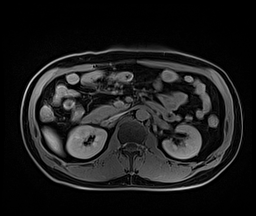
Gadoxetic acid (Gd-EOB-DTPA) enhanced liver MRI, hepatobiliary phase, transverse slice.
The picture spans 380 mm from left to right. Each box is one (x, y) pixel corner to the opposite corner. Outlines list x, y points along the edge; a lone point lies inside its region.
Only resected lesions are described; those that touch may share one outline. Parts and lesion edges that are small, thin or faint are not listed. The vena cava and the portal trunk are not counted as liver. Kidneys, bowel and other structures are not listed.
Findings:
- Liver: outline 43,128 47,128 52,132 52,133 54,135 54,136 60,142 60,143 61,144 61,149 62,150 63,153 60,153 58,151 55,150 51,146 49,145 49,144 47,142 47,140 46,139 45,136 43,134 43,132 42,131 42,129
- Right paraspinal muscle group: outline 112,156 117,156 120,158 126,159 129,163 129,166 127,170 125,171 125,174 113,177 109,180 89,180 75,174 67,168 69,166 94,167 97,163
- Left paraspinal muscle group: outline 149,155 162,159 170,166 172,164 188,166 190,171 177,181 153,181 142,177 138,174 139,170 134,168 134,162 138,157 141,157 144,162
No lesion that was later resected is cut by this slice.